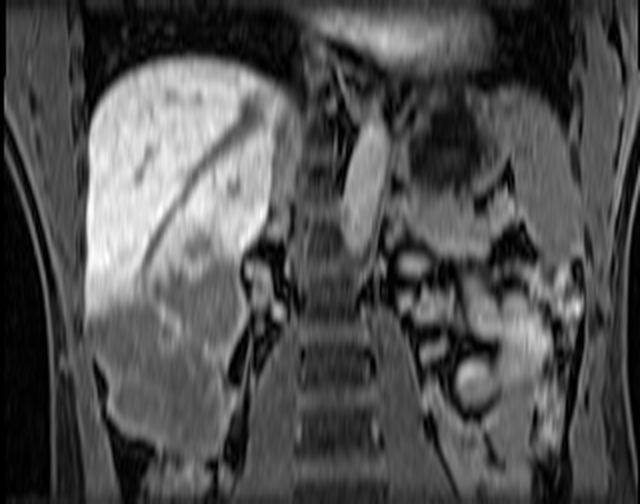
Gadoxetic acid (Gd-EOB-DTPA) enhanced liver MRI, hepatobiliary phase, coronal reformat.
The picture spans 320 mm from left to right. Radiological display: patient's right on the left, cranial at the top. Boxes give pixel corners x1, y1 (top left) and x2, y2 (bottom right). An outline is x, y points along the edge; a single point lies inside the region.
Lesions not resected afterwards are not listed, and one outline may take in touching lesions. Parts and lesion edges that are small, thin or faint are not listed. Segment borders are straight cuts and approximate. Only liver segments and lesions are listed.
On this slice:
- Segment 5: (164, 375)
- Segment 6: outline 147,188 269,189 257,236 239,253 244,321 181,321 172,313 218,295 170,292 204,280 204,272 142,271 158,264 134,257 139,245 154,243 138,236 158,208
- Segment 7: outline 169,56 238,63 267,91 277,92 269,188 149,188 163,175 182,175 190,166 186,155 198,148 179,146 172,132 94,125 98,106 115,84
- Segment 8: outline 93,126 136,126 139,133 172,133 179,147 196,147 197,152 185,155 189,166 182,174 163,174 160,181 149,181 146,188 90,188
- Focal liver lesion: x1=84 y1=238 x2=243 y2=461; located in segment 5 with extension into segment 6; 113 mm across on this slice; hypointense to the surrounding liver